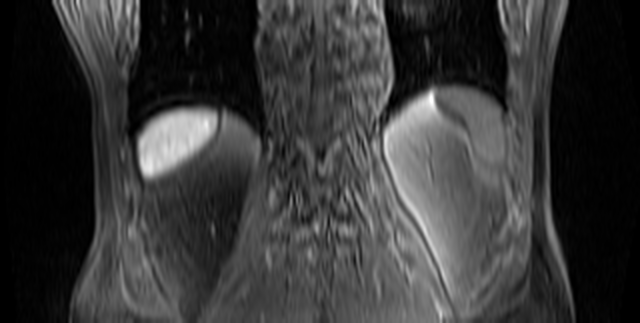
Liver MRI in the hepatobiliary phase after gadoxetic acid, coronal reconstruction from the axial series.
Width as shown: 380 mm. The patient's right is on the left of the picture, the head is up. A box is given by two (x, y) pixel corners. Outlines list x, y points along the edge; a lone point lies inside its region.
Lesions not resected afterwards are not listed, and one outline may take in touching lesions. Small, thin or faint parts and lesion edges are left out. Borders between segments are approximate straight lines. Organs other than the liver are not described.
Couinaud segment VI: outline (169, 111) (212, 111) (215, 124) (193, 155) (179, 160) (170, 171) (160, 171) (158, 176) (145, 176) (140, 165) (138, 142) (150, 122) (166, 116).
This slice passes through no resected lesion.